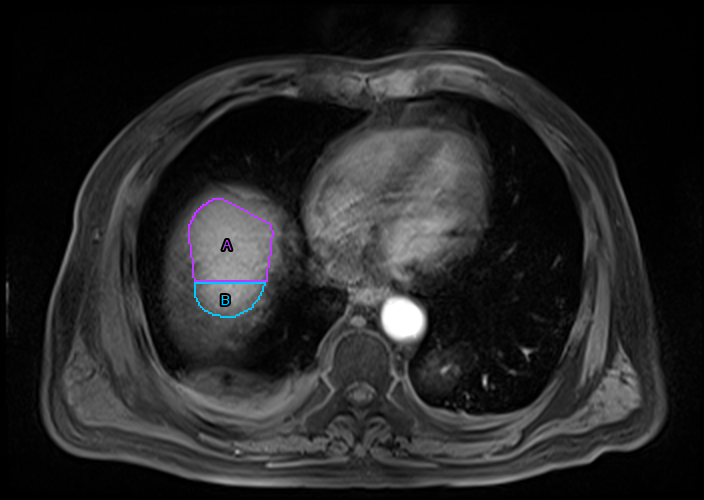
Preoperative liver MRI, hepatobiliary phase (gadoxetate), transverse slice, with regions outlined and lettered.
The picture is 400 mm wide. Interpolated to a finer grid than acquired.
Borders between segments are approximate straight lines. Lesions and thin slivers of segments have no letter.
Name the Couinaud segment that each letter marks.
A: segment 8
B: segment 7